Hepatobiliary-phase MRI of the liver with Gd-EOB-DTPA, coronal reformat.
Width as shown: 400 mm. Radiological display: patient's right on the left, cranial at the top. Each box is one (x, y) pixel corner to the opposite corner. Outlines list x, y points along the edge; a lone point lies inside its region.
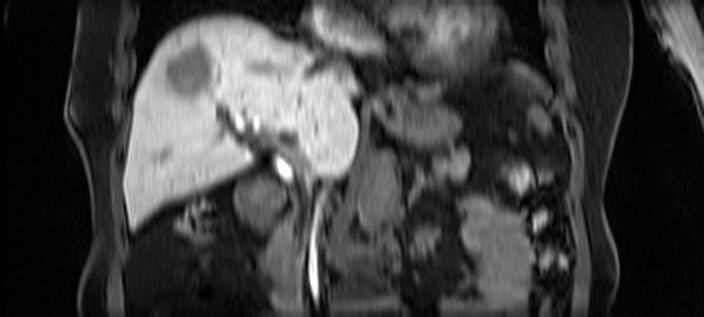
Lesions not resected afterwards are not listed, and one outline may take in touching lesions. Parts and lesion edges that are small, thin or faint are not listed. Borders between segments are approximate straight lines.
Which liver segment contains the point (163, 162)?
Segment V.
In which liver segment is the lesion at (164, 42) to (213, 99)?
Segment VIII.
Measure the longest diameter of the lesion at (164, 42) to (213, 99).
About 36 mm.
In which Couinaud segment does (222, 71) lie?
Segment VIII.
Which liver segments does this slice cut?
Segments I, IV, V and VIII.